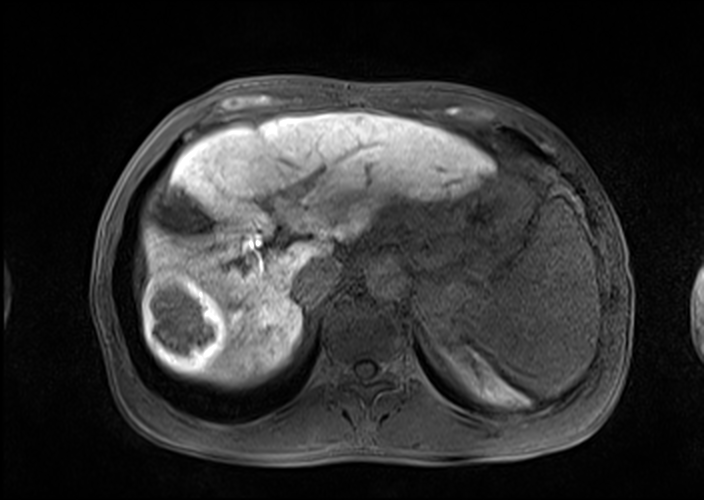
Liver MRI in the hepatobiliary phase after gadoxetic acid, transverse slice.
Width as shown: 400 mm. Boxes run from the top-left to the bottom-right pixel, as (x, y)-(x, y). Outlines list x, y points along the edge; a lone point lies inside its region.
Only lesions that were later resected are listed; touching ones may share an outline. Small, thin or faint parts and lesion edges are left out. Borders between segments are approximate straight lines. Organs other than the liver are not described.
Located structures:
- S1: (288, 240)-(333, 271)
- S3: (252, 110)-(495, 241)
- S4: outline (226, 128) (251, 128) (307, 235) (276, 231) (269, 239) (258, 241) (238, 233) (227, 223) (210, 221) (193, 197) (172, 187) (170, 180) (178, 158) (194, 142)
- S7: outline (288, 294) (303, 314) (299, 351) (287, 369) (255, 387) (220, 387) (182, 375) (162, 363) (144, 339) (144, 328)
- S8: outline (146, 218) (186, 234) (201, 234) (214, 224) (227, 224) (238, 234) (245, 234) (270, 250) (287, 252) (287, 261) (297, 272) (291, 293) (142, 329) (140, 292) (146, 277) (142, 222)
- Liver lesion: (142, 266)-(225, 373); in S7 and S8; longest diameter 64 mm here